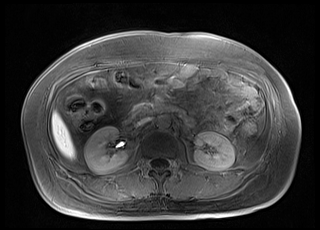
Gadoxetic acid (Gd-EOB-DTPA) enhanced liver MRI, hepatobiliary phase, axial image.
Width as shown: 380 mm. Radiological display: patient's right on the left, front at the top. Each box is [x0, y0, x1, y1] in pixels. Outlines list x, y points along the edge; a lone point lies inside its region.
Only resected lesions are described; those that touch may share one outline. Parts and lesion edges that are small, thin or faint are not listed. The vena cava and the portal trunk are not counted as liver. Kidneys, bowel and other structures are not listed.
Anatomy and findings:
- Liver: outline 54,113 60,118 69,136 73,148 73,155 71,157 62,152 55,139 52,124 52,117
- Right paraspinal muscle group: [83, 172, 157, 200]
- Left paraspinal muscle group: (188, 186)
No lesion that was later resected is cut by this slice.